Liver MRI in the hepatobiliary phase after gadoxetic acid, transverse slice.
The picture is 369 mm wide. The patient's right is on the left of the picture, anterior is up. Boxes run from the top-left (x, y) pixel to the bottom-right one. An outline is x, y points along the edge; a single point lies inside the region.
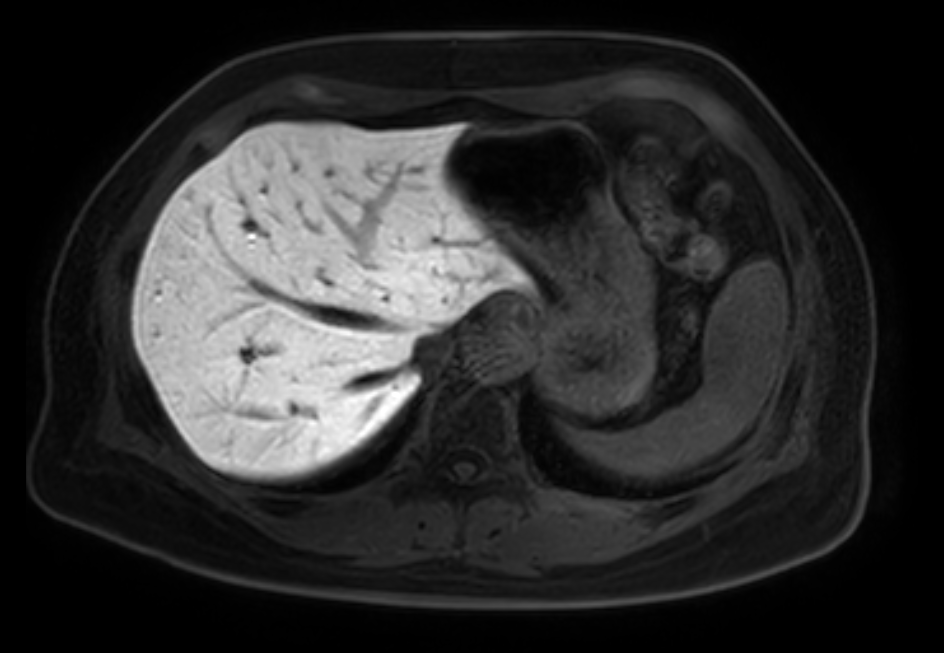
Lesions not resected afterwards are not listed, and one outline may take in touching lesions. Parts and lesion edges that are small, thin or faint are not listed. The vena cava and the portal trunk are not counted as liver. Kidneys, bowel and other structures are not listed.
Liver: (132, 123) to (540, 473). The spleen is seen at outline 763,262 784,287 785,341 764,401 729,441 667,472 621,472 562,433 560,427 628,434 682,407 706,375 703,351 714,299 741,271.